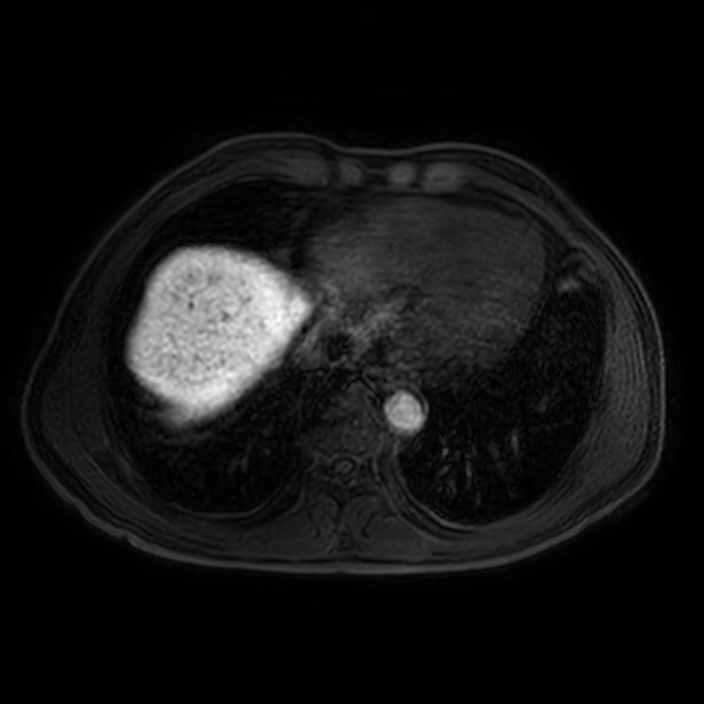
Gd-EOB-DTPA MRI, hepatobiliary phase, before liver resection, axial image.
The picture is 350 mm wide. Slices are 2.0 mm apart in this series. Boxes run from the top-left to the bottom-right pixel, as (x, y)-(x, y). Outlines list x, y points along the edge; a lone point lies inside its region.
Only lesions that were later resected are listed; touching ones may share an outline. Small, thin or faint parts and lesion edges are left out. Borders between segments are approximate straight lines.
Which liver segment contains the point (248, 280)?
Segment IV (left medial section).
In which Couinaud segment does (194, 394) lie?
Segment VII (right posterior section, superior).
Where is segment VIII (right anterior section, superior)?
Outline (170, 258) (258, 316) (287, 330) (289, 337) (277, 357) (259, 365) (224, 365) (142, 379) (130, 363) (130, 338) (148, 286) (158, 268).
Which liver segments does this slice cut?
Segments IV, VII and VIII.
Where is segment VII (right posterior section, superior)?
Outline (260, 364) (265, 367) (221, 407) (185, 421) (174, 419) (170, 402) (144, 381) (208, 368).